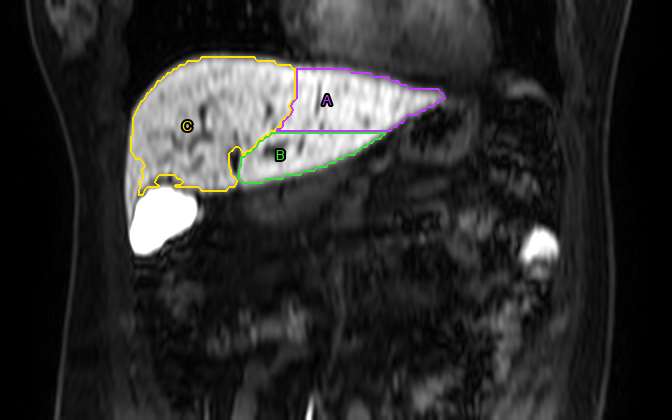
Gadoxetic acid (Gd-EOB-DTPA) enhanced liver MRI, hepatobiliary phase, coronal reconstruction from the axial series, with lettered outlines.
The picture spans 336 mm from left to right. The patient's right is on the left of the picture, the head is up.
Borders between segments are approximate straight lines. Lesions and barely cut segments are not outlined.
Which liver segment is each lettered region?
A: segment II
B: segment III
C: segment IV